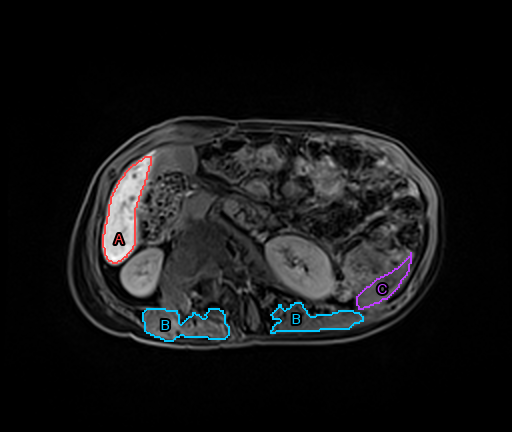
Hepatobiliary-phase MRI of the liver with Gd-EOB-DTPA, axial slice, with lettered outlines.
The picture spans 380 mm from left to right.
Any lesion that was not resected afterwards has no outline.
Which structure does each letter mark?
A: liver
B: paraspinal muscle group
C: spleen